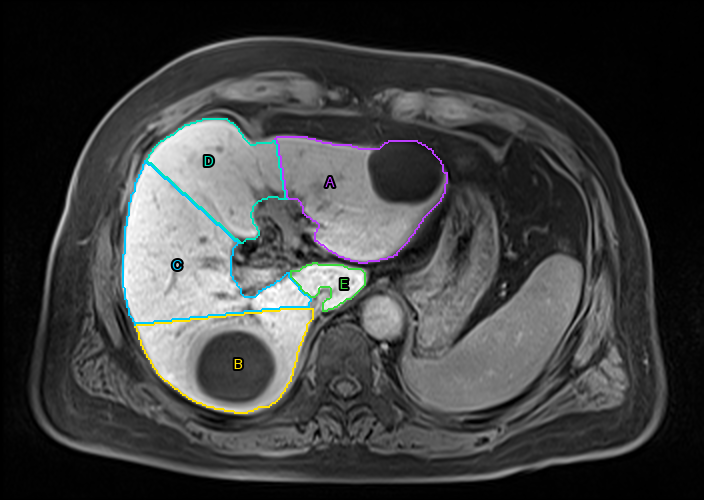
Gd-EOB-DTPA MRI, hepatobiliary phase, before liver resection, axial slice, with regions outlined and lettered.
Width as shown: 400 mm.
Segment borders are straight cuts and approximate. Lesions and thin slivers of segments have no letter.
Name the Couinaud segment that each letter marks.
A: segment II (left lateral section, superior)
B: segment VII (right posterior section, superior)
C: segment VIII (right anterior section, superior)
D: segment IV (left medial section)
E: segment I (caudate lobe)